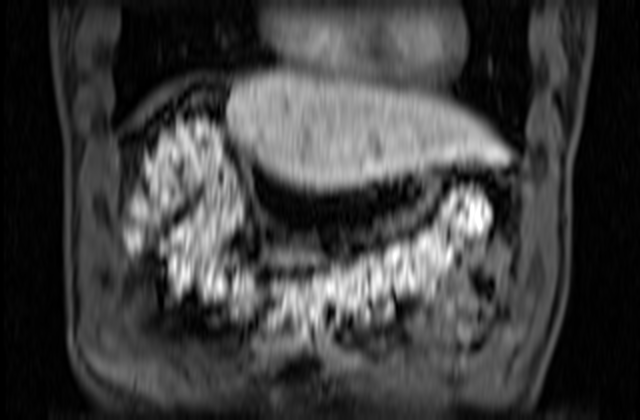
Liver MRI in the hepatobiliary phase after gadoxetic acid, coronal reformat.
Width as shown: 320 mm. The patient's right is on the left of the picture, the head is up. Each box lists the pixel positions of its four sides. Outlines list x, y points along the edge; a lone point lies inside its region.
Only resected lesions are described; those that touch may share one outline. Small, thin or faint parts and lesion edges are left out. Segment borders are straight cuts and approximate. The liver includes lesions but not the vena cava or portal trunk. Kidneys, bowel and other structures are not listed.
On this slice:
- Liver: left=226, top=70, right=503, bottom=188
This slice passes through no resected lesion.